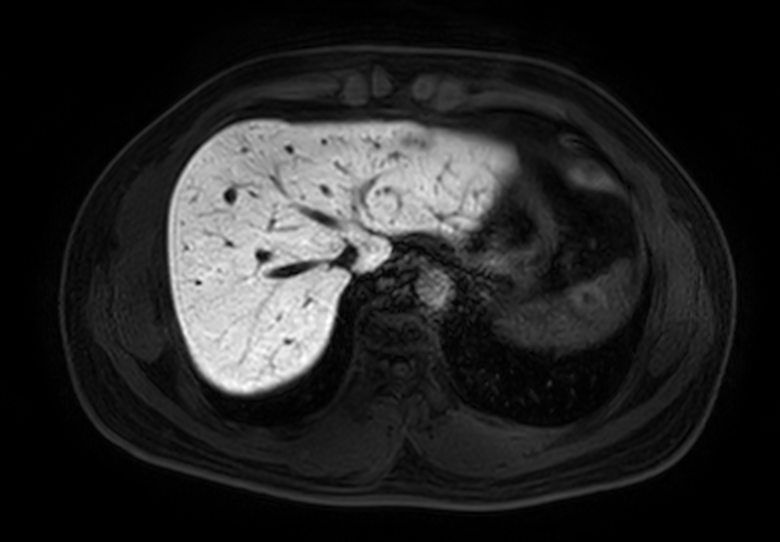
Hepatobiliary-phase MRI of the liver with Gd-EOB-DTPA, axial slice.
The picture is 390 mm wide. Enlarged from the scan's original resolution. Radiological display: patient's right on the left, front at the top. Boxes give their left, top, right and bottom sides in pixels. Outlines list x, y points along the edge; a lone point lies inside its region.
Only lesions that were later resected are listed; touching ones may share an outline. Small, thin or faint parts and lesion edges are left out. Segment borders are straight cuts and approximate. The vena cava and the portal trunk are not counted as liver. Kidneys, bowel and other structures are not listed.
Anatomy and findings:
- Liver: left=168, top=120, right=519, bottom=389
- Spleen: outline (622, 262) (629, 268) (627, 303) (623, 304) (615, 327) (606, 329) (599, 339) (579, 347) (538, 347) (522, 345) (521, 341) (504, 335) (502, 322) (510, 312) (526, 304) (551, 304) (552, 300) (569, 298)
- Liver lesion: left=402, top=134, right=429, bottom=149; in segment II; 14 mm across on this slice; hypointense to the surrounding liver